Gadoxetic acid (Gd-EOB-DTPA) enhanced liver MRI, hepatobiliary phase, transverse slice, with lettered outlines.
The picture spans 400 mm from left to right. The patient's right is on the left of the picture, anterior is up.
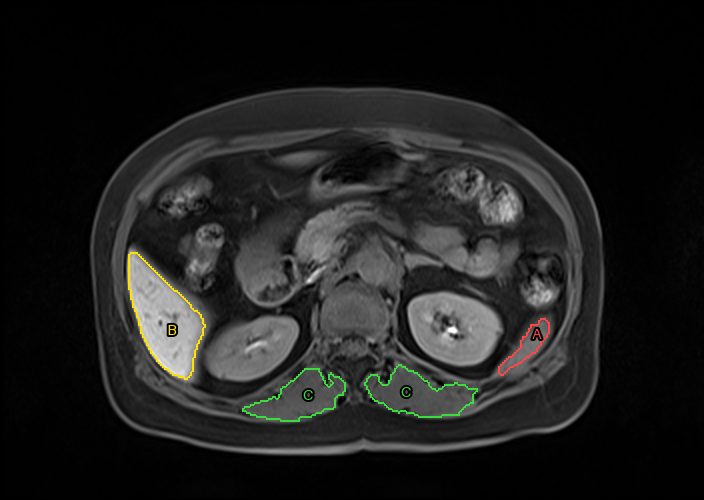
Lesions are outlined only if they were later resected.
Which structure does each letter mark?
A: spleen
B: liver
C: paraspinal muscle group